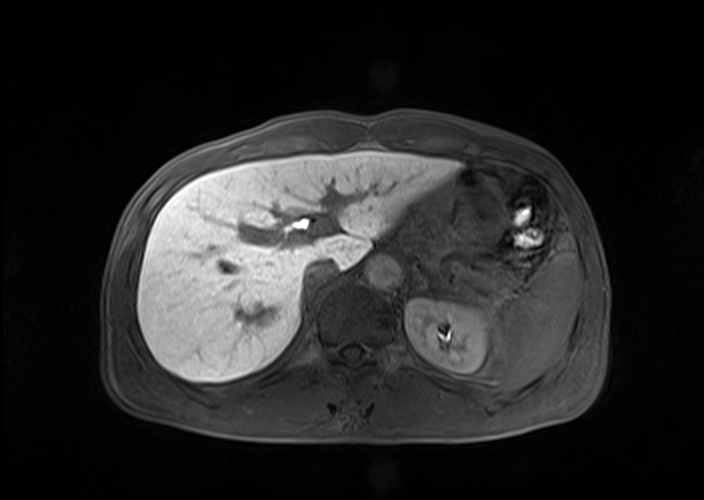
Gd-EOB-DTPA MRI, hepatobiliary phase, before liver resection, axial image.
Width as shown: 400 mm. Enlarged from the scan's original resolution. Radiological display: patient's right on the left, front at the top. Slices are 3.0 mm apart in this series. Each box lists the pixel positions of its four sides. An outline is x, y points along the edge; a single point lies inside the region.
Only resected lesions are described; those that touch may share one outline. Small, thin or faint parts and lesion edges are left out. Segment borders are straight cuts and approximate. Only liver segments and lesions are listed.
{"segment 1": "outline (332, 234) (351, 234) (356, 238) (371, 240) (371, 249) (353, 267) (345, 271) (340, 271) (333, 259) (304, 263) (302, 246)", "segment 3": "outline (358, 150) (413, 152) (457, 160) (463, 167) (412, 201) (399, 221) (381, 237) (364, 239) (336, 227) (334, 154)", "segment 4": "outline (302, 154) (333, 156) (335, 231) (298, 245) (220, 170) (254, 160)", "segment 7": "outline (144, 252) (301, 284) (299, 327) (271, 363) (245, 377) (225, 383) (186, 381) (156, 361) (140, 331) (138, 284)", "segment 8": "outline (212, 170) (223, 172) (284, 234) (301, 246) (301, 259) (305, 264) (301, 283) (144, 251) (156, 214) (172, 192)", "focal liver lesion": "outline (258, 298) (268, 306) (277, 306) (277, 319) (275, 320) (275, 323) (267, 329) (262, 329) (261, 327) (254, 329) (253, 327) (250, 327) (244, 319) (246, 316) (249, 316) (252, 313) (252, 306); in segment 7; 20 mm across on this slice; hypointense to the surrounding liver"}